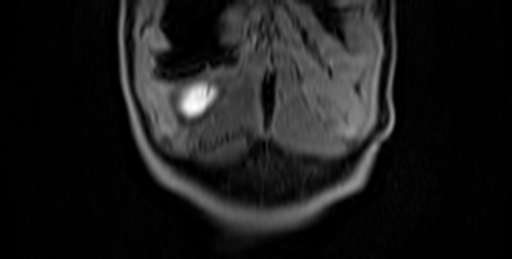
Gadoxetic acid (Gd-EOB-DTPA) enhanced liver MRI, hepatobiliary phase, coronal reformat.
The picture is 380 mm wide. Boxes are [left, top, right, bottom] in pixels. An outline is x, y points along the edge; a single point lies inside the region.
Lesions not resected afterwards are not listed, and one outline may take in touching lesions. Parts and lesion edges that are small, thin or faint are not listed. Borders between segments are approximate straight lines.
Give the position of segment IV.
[182, 85, 207, 116].
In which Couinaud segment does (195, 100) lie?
Segment IV.
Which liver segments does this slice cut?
Segment IV.